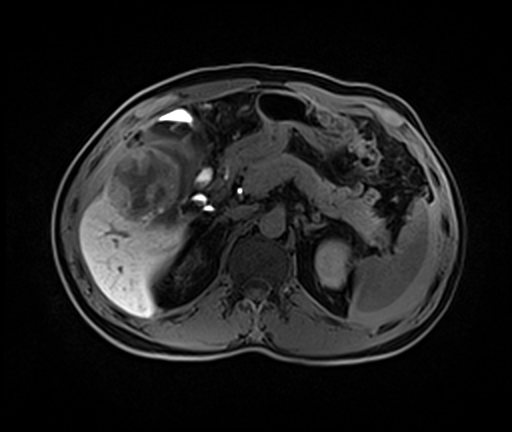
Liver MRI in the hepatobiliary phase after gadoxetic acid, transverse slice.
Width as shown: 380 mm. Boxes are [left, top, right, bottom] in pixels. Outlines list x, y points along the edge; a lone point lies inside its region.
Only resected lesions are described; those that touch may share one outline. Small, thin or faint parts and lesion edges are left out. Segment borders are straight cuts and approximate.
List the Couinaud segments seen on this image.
Segments V and VI.
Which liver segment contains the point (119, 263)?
Segment VI.
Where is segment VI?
Outline 150,232 183,232 183,243 165,267 152,271 145,278 151,288 149,297 153,302 153,317 140,317 114,307 100,291 92,279 84,256 80,253 80,234.
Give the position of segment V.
Outline 156,140 179,142 189,156 189,191 187,197 179,204 185,231 80,233 80,216 84,208 90,198 108,181 110,172 118,160 128,148.
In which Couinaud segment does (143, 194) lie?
Segment V.
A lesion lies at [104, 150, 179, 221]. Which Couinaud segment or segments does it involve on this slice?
Segment V.
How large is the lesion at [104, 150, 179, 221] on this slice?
About 58 mm.
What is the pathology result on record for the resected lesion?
Hepatocellular carcinoma.